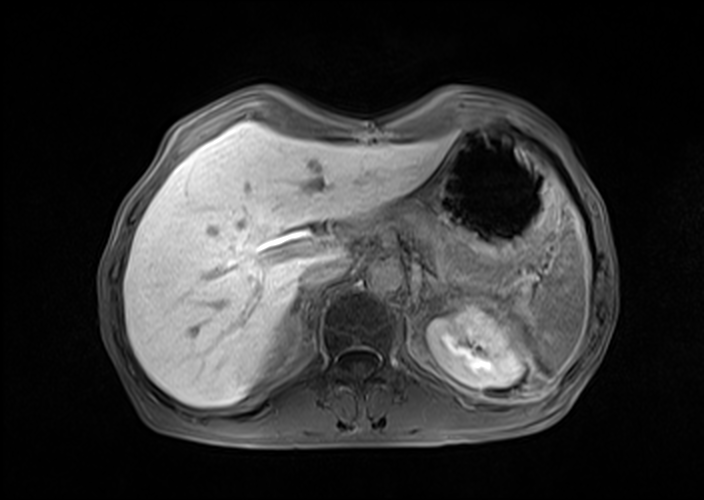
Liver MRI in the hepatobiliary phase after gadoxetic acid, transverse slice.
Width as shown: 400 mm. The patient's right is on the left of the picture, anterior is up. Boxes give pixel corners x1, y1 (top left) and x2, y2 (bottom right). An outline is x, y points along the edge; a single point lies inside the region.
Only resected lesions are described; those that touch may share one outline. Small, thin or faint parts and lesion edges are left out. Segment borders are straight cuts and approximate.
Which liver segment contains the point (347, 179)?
Segment III.
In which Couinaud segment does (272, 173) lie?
Segment IV.
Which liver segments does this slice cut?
Segments I, III, IV, VII and VIII.